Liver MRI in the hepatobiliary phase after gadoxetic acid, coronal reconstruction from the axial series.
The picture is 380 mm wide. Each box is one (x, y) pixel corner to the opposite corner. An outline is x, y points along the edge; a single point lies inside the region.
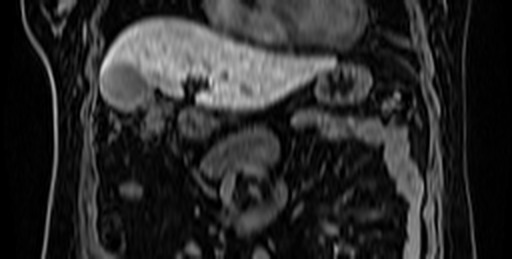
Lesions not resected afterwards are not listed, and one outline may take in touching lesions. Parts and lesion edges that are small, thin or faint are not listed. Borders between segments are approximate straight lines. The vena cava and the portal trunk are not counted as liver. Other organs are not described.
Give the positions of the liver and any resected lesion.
The liver lies at (102, 16) to (335, 108).
This slice passes through no resected lesion.